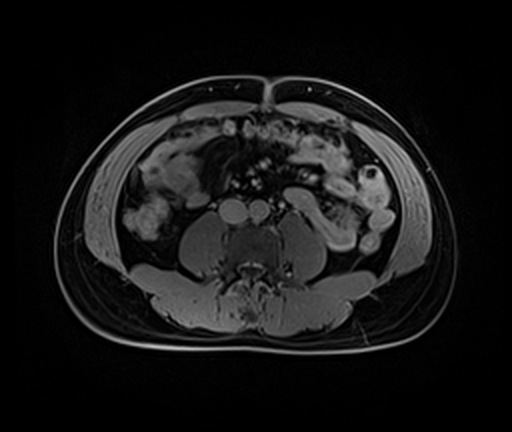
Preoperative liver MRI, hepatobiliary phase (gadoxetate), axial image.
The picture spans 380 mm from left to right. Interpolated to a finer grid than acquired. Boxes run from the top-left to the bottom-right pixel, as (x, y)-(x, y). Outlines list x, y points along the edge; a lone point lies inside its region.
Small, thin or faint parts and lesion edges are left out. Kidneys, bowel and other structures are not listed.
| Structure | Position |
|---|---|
| right paraspinal muscle group (erector spinae) | outline (212, 280) (221, 282) (221, 287) (215, 292) (216, 296) (243, 298) (245, 309) (240, 309) (237, 315) (245, 320) (245, 325) (239, 329) (214, 331) (209, 327) (186, 327) (152, 305) (152, 300) (160, 294) (191, 290) (205, 286) |
| left paraspinal muscle group (erector spinae) | outline (286, 288) (311, 288) (333, 294) (347, 304) (347, 317) (344, 317) (339, 325) (308, 325) (293, 335) (268, 335) (264, 331) (266, 300) (274, 296) (283, 300) (286, 297) |